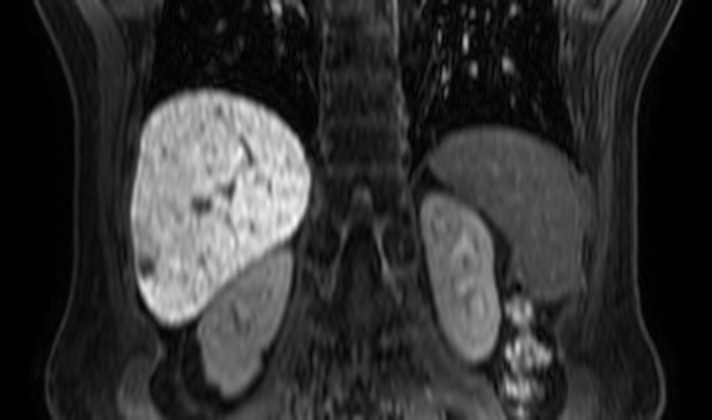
Preoperative liver MRI, hepatobiliary phase (gadoxetate), coronal reformat.
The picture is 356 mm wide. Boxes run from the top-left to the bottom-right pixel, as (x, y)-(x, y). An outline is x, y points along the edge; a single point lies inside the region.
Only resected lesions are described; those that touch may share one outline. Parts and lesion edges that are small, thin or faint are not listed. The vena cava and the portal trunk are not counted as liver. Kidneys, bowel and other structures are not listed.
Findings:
- Liver: outline (187, 92) (224, 92) (250, 100) (276, 116) (303, 153) (309, 186) (305, 206) (286, 239) (235, 271) (190, 319) (169, 323) (156, 314) (142, 294) (144, 289) (136, 282) (132, 257) (138, 253) (130, 234) (134, 230) (132, 201) (140, 141) (152, 113) (167, 100)
- Spleen: outline (467, 128) (522, 132) (552, 148) (581, 185) (573, 189) (575, 202) (583, 209) (573, 265) (579, 274) (560, 295) (533, 295) (520, 282) (512, 245) (494, 221) (470, 195) (455, 191) (436, 174) (436, 153)
- Liver lesion 1: outline (137, 256) (152, 256) (153, 257) (153, 266) (155, 270) (152, 275) (142, 274) (142, 269) (136, 258); longest diameter 12 mm here; darker than the surrounding parenchyma
- Liver lesion 2: outline (193, 196) (209, 197) (211, 201) (211, 210) (206, 215) (195, 215) (190, 210) (190, 201); 12 mm across on this slice; hypointense to the surrounding liver